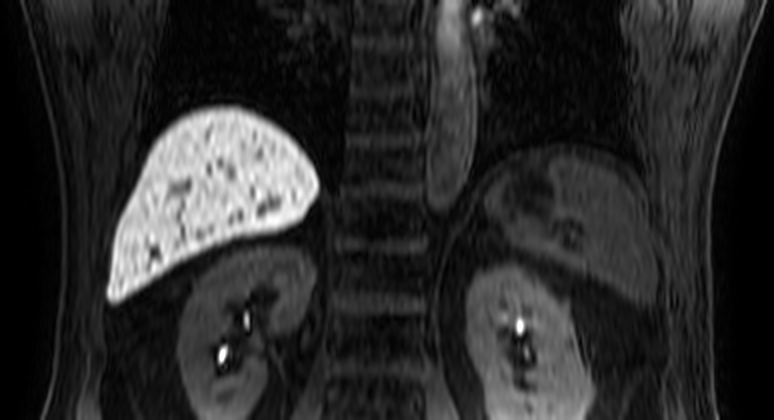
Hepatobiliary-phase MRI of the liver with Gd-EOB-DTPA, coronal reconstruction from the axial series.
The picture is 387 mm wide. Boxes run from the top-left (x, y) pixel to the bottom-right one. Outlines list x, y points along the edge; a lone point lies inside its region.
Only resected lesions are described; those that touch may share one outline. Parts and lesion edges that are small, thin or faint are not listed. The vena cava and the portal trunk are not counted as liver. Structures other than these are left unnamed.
Liver: outline 205,108 240,108 280,128 305,157 317,181 317,190 300,219 289,219 280,227 235,235 205,247 168,271 157,271 120,299 113,299 106,286 110,253 148,149 162,129 165,131 183,116. The spleen lies at outline 497,184 500,184 505,189 501,193 501,202 505,205 504,215 491,215 488,210 488,205 484,202 488,198 490,189 494,188 and outline 557,156 602,160 629,189 657,273 655,298 648,303 627,299 598,275 585,275 552,255 525,251 508,234 507,220 528,220 555,244 570,251 582,246 576,221 554,214.